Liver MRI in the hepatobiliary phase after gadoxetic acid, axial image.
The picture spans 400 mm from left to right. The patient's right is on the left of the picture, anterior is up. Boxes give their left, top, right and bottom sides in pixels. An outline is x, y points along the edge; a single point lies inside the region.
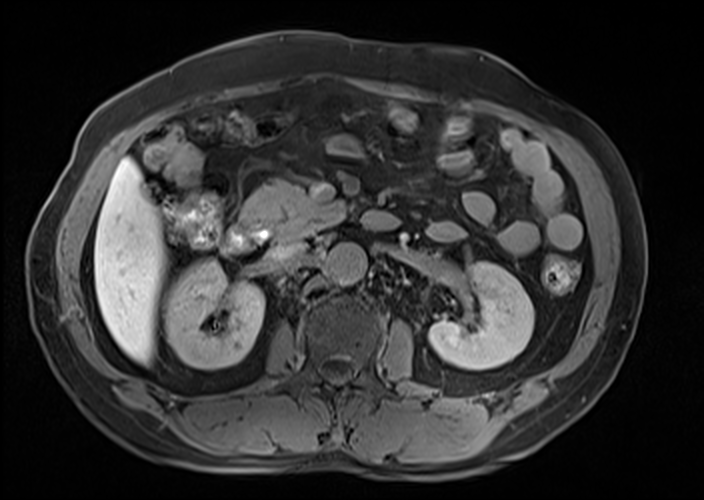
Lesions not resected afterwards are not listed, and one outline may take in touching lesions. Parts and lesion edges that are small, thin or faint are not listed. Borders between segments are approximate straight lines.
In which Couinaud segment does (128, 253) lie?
Segment 5.
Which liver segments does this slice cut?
Segments 5 and 6.
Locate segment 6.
Outline (110, 294) (155, 294) (149, 367) (132, 357) (110, 331) (98, 299) (98, 296).
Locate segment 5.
Outline (126, 156) (137, 168) (141, 193) (157, 218) (161, 242) (157, 291) (98, 295) (94, 255) (98, 220) (112, 178).